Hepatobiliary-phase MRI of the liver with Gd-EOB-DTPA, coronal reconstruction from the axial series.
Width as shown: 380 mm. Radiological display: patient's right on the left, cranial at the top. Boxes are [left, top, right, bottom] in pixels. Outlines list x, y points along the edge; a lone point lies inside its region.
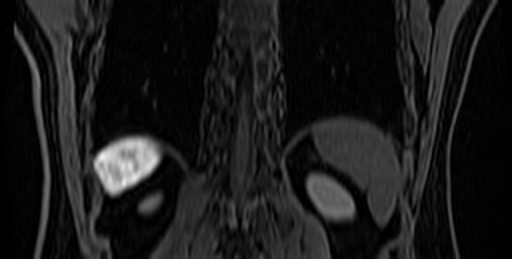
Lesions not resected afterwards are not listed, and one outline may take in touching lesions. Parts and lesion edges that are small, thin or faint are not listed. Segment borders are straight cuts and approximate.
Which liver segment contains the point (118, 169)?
Couinaud segment VI.
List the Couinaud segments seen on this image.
Couinaud segments VI and VII.
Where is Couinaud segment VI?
Outline 107,149 154,149 157,160 151,172 141,177 134,185 127,185 117,193 108,193 94,164 98,154.